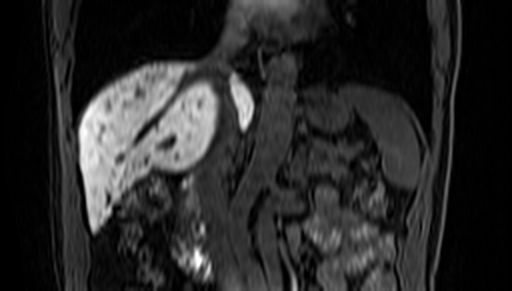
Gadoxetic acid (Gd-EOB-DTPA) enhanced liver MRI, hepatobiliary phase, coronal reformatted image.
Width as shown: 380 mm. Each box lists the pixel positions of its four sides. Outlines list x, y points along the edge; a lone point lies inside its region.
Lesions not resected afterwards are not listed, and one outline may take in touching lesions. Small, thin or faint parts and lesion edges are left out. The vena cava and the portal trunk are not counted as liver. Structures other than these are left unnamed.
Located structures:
- Liver: left=80, top=61, right=215, bottom=229 and left=230, top=77, right=253, bottom=128
- Spleen: outline (339, 89) (378, 89) (403, 110) (415, 134) (419, 154) (419, 172) (415, 174) (417, 180) (412, 185) (395, 185) (388, 174) (382, 172) (388, 152) (384, 138) (362, 116) (348, 96) (338, 95)